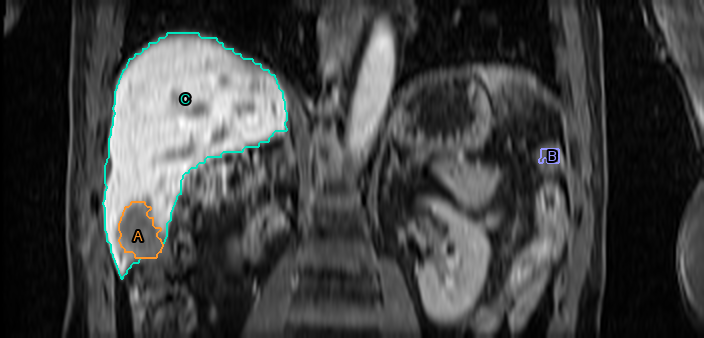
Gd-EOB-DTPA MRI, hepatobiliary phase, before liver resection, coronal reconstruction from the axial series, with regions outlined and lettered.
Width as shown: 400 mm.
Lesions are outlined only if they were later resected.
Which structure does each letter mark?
A: liver lesion (later resected)
B: spleen
C: liver